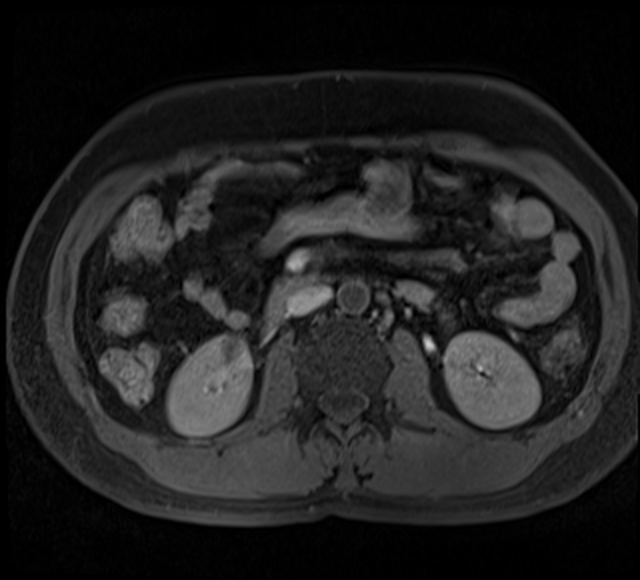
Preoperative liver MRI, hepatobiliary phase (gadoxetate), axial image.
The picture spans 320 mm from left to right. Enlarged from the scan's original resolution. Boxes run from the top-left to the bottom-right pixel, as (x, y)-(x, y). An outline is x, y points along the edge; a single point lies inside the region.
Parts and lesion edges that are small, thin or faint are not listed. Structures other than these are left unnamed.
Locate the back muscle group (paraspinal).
The right back muscle group (paraspinal) is seen at (156, 432)-(339, 497). The left back muscle group (paraspinal) lies at (352, 428)-(535, 497).